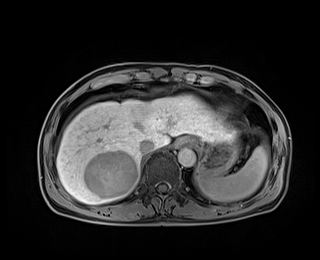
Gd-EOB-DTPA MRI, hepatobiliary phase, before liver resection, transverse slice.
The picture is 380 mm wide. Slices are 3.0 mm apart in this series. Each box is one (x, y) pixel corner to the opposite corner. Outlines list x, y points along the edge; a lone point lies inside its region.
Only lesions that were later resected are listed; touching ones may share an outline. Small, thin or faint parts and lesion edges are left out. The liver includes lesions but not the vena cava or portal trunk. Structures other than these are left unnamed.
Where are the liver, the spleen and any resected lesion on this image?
The liver lies at outline 186,93 197,96 227,127 239,130 231,142 209,143 200,135 182,132 155,148 147,137 138,143 139,179 126,196 91,204 66,190 57,172 56,158 66,128 80,112 107,101 120,104 134,99 149,103. Spleen: outline 259,148 262,149 266,155 265,169 260,179 248,192 236,197 217,198 207,193 198,183 198,176 200,174 206,174 207,176 216,178 233,176 249,162 249,160 254,156 255,150. The focal liver lesion is seen at outline 114,150 122,150 131,156 138,167 138,175 133,187 127,193 114,198 102,199 93,194 87,188 84,179 85,170 91,159 99,153, longest diameter 67 mm here, hypointense to the surrounding liver.